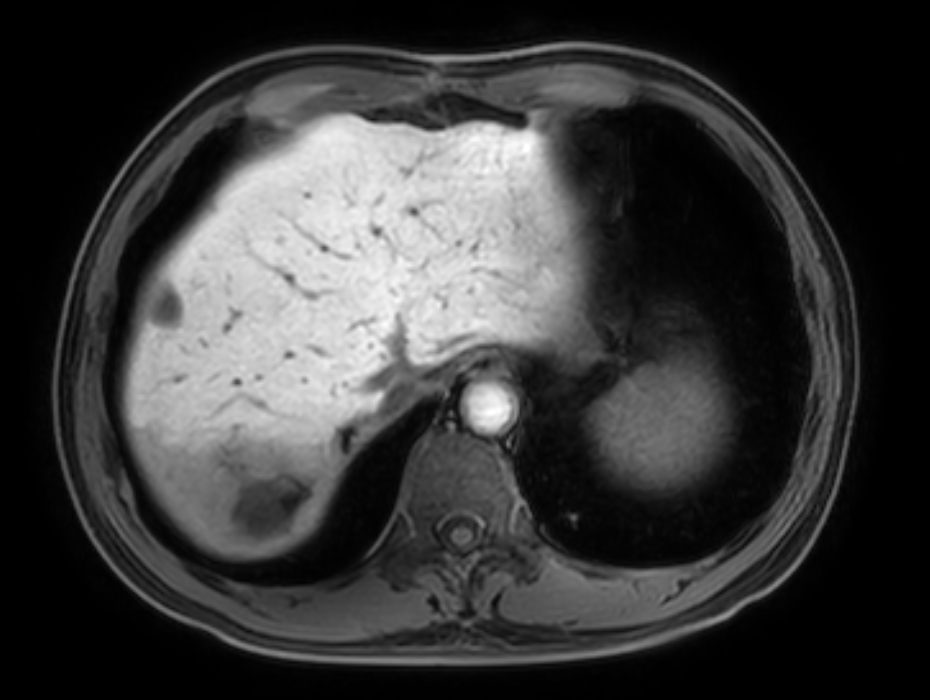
Hepatobiliary-phase MRI of the liver with Gd-EOB-DTPA, axial slice.
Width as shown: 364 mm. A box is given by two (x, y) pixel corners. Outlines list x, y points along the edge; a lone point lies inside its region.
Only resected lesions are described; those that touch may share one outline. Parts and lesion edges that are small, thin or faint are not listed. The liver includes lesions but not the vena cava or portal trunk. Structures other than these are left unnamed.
The liver is seen at (126, 117)-(579, 556). The spleen lies at (601, 367)-(712, 477). Lesion 1: (149, 283)-(183, 327), 18 mm across on this slice, darker than the surrounding parenchyma. Lesion 2: (230, 471)-(313, 540), longest diameter 35 mm here, hypointense relative to the liver.